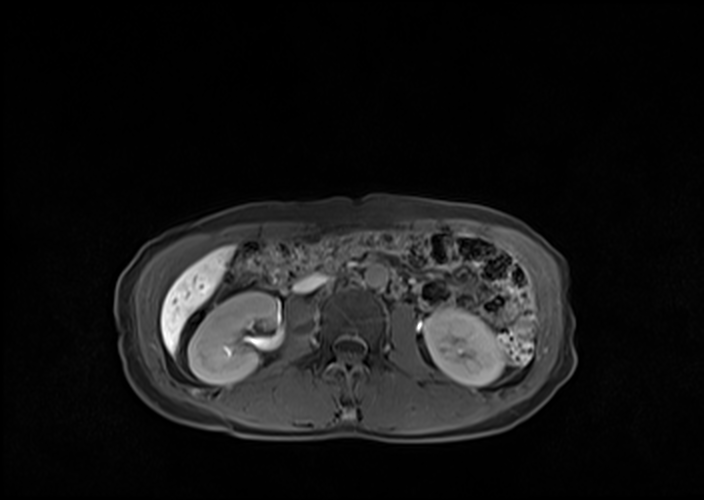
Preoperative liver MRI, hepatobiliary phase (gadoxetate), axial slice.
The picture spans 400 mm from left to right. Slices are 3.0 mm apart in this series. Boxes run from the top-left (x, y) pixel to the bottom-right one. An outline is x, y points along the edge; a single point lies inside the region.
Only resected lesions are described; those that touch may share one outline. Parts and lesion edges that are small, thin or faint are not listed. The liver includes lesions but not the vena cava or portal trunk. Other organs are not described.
The liver is seen at outline 222,246 235,246 235,253 211,295 183,322 177,334 175,353 170,353 162,335 164,296 184,270. The right paraspinal muscle group (erector spinae) lies at (216, 370) to (337, 425). The left paraspinal muscle group (erector spinae) is seen at (356, 376) to (483, 429).
No lesion that was later resected is cut by this slice.